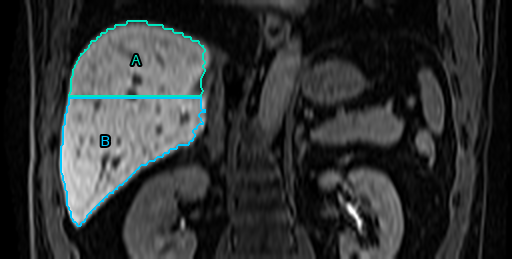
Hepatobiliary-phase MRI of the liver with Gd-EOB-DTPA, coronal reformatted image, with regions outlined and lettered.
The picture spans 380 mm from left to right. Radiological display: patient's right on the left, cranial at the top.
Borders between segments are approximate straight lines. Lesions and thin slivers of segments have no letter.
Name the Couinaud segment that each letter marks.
A: segment VIII
B: segment V